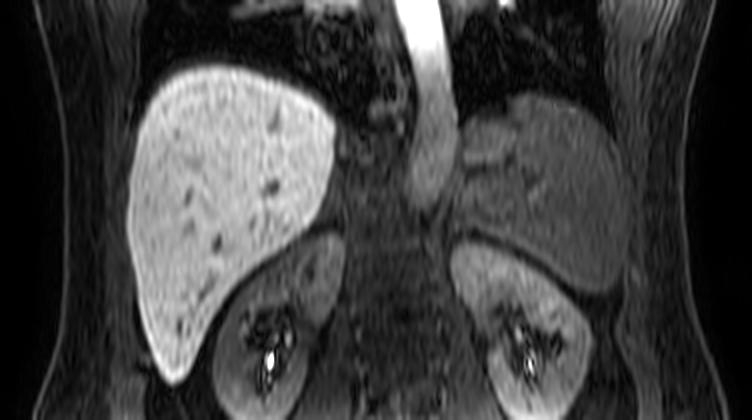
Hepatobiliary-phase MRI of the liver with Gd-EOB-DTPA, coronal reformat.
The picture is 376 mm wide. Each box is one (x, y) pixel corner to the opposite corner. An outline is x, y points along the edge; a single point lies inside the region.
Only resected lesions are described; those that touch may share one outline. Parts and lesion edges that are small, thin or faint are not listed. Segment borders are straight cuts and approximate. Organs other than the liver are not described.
Segment VI: (192, 235). Segment VII lies at (215, 119).